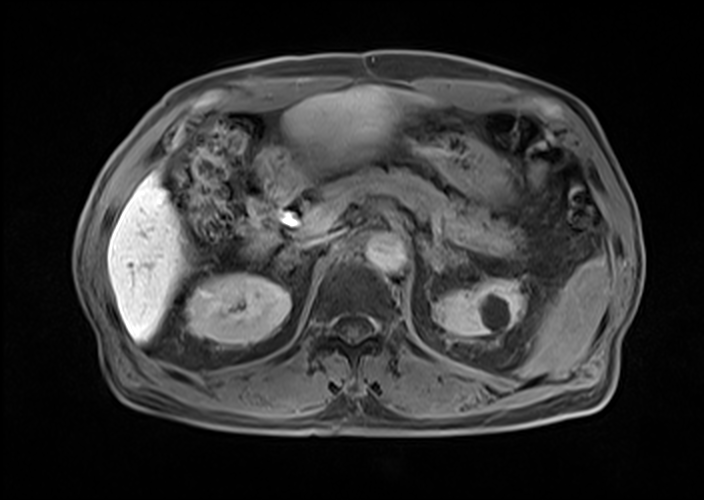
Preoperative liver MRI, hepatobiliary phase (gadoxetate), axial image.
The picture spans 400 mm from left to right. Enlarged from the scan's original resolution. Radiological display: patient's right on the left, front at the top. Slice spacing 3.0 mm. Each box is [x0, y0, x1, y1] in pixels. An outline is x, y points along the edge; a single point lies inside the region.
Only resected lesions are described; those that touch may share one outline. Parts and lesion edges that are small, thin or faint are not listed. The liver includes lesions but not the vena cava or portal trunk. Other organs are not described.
{"liver": "[108, 172, 189, 343] and [282, 84, 435, 159]", "spleen": "[538, 262, 607, 359]", "right paraspinal muscle group": "[214, 354, 349, 415]", "left paraspinal muscle group": "[362, 356, 485, 415]"}
No lesion that was later resected is cut by this slice.